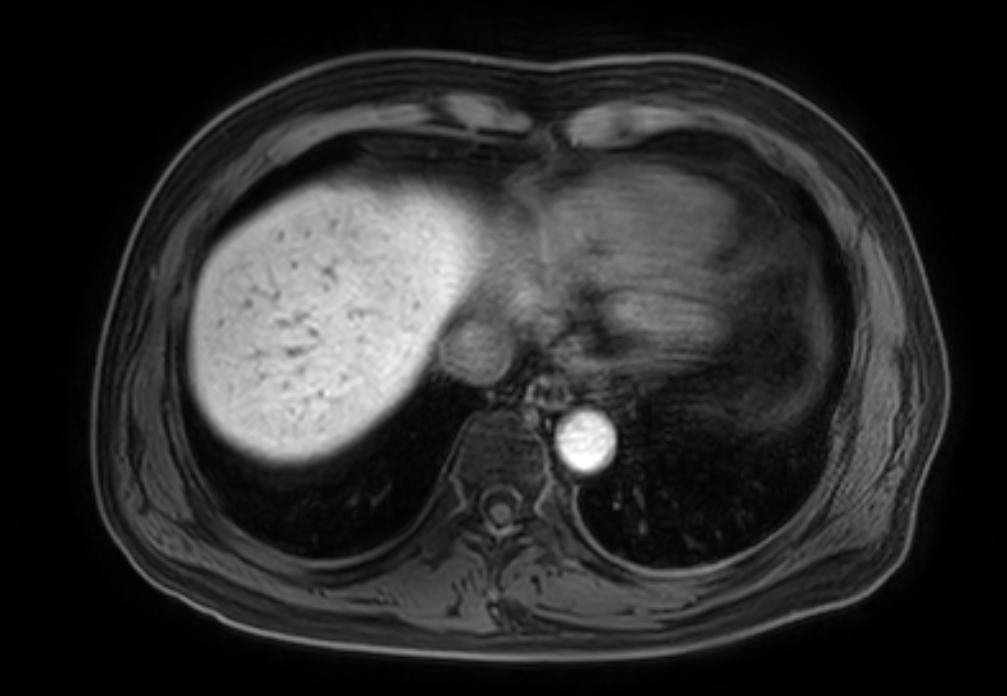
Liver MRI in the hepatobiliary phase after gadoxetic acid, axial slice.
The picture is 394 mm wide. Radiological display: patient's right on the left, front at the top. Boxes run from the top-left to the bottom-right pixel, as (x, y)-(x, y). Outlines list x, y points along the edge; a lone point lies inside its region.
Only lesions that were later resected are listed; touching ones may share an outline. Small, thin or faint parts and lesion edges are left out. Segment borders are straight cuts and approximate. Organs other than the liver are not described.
Anatomy and findings:
- Couinaud segment II: (442, 233)
- Couinaud segment IV: (339, 245)
- Couinaud segment VII: (310, 442)
- Couinaud segment VIII: (267, 361)
This slice passes through no resected lesion.